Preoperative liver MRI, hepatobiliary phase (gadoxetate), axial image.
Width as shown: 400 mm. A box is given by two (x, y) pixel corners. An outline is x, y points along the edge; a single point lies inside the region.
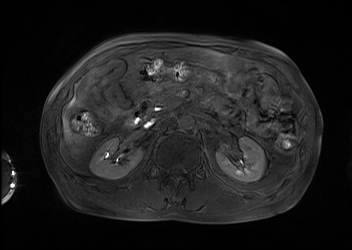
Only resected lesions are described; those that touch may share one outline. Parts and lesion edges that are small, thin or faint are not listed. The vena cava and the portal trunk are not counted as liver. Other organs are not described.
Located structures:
- Liver: (67, 133)
- Right back muscle group (paraspinal): outline (152, 179) (157, 184) (159, 193) (162, 193) (165, 188) (171, 190) (170, 198) (166, 198) (164, 204) (159, 209) (144, 205) (139, 209) (132, 210) (110, 201) (111, 193) (117, 190) (128, 190) (134, 184)
- Left back muscle group (paraspinal): (204, 193)